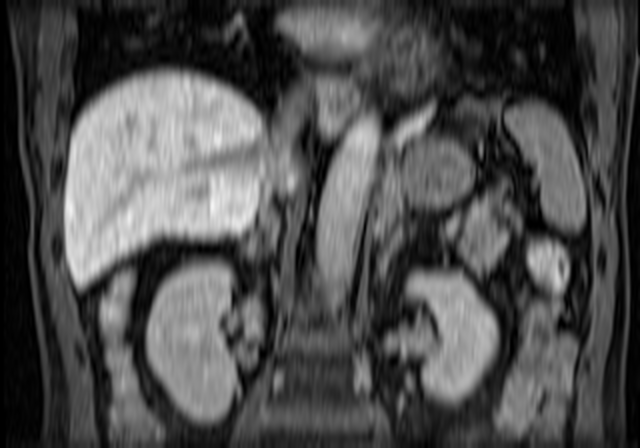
Gd-EOB-DTPA MRI, hepatobiliary phase, before liver resection, coronal reconstruction from the axial series.
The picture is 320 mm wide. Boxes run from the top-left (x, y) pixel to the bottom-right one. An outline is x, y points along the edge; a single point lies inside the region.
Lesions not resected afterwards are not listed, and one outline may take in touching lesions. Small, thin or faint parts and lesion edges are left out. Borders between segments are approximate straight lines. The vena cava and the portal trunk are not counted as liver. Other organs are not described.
The liver lies at outline 155,63 208,70 259,113 267,173 257,190 253,215 242,230 229,230 226,237 151,237 138,251 121,251 114,265 93,274 88,286 75,286 64,257 62,225 76,120 105,84 128,77 131,70 152,70 and point (414, 129). The spleen is seen at outline 527,98 540,98 563,120 583,197 583,215 574,230 561,230 558,223 550,222 542,201 542,176 536,162 530,159 518,134 508,124 510,106 524,105.
This slice passes through no resected lesion.